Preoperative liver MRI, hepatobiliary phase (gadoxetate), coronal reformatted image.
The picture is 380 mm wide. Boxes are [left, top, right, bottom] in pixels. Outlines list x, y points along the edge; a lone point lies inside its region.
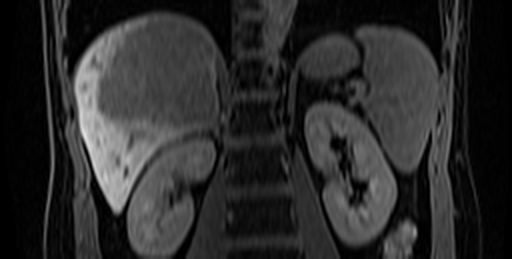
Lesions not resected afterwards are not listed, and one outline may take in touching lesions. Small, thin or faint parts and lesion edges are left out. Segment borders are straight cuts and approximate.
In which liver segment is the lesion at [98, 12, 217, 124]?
Segment VII with extension into segment VI.
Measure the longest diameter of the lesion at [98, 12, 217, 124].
About 101 mm.
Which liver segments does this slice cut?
Segments VI and VII.
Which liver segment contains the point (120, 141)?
Segment VI.